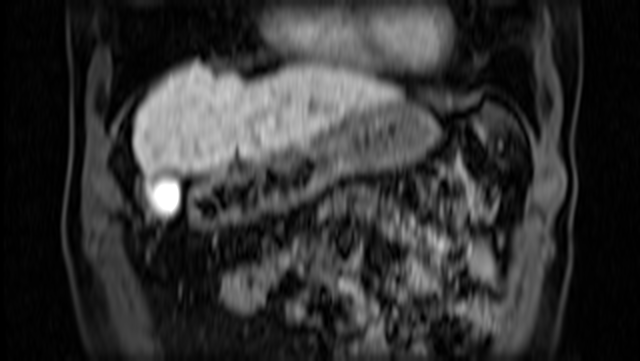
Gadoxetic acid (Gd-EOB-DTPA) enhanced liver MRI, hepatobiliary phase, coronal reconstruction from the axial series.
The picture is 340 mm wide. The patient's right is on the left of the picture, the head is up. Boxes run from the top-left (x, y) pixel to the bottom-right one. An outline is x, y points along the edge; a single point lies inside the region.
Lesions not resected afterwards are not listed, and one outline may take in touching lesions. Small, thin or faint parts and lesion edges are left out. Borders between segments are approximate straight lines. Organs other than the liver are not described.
Segment II (left lateral section, superior) lies at outline 297,62 358,68 385,85 394,85 399,100 369,106 366,112 349,112 336,123 258,123 274,88 274,74 294,68. Segment III (left lateral section, inferior) lies at outline 255,124 329,124 329,128 313,134 302,146 289,146 286,151 273,151 260,163 247,163 238,148. Segment IV (left medial section) occupies outline 193,62 211,73 236,73 239,79 273,79 269,100 257,123 243,136 241,145 222,168 189,168 186,174 182,168 143,168 134,150 138,108 169,73 177,68 190,68.
No lesion that was later resected is cut by this slice.